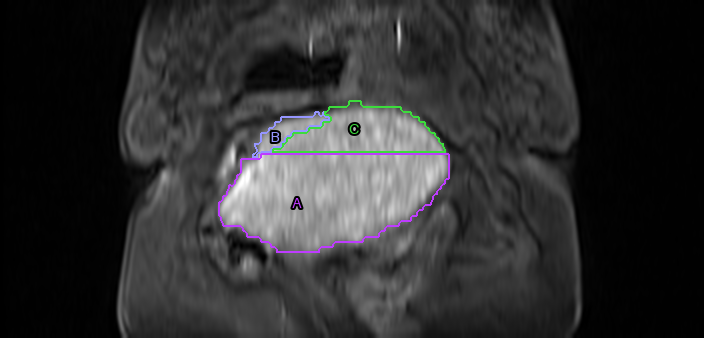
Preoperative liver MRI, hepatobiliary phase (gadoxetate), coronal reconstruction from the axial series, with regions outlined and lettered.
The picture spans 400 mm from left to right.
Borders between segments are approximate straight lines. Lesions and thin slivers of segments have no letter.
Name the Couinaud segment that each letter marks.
A: S3
B: S4
C: S2